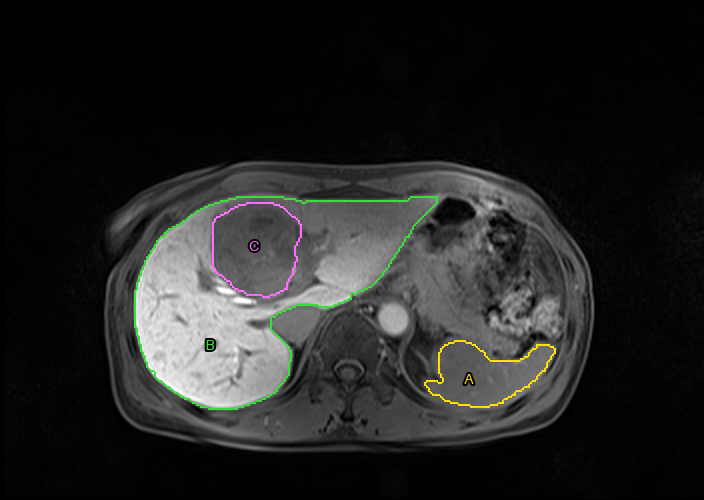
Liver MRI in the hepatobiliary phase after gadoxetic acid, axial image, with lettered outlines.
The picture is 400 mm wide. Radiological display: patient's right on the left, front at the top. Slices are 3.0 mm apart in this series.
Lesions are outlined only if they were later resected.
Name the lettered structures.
A: spleen
B: liver
C: focal liver lesion (later resected)